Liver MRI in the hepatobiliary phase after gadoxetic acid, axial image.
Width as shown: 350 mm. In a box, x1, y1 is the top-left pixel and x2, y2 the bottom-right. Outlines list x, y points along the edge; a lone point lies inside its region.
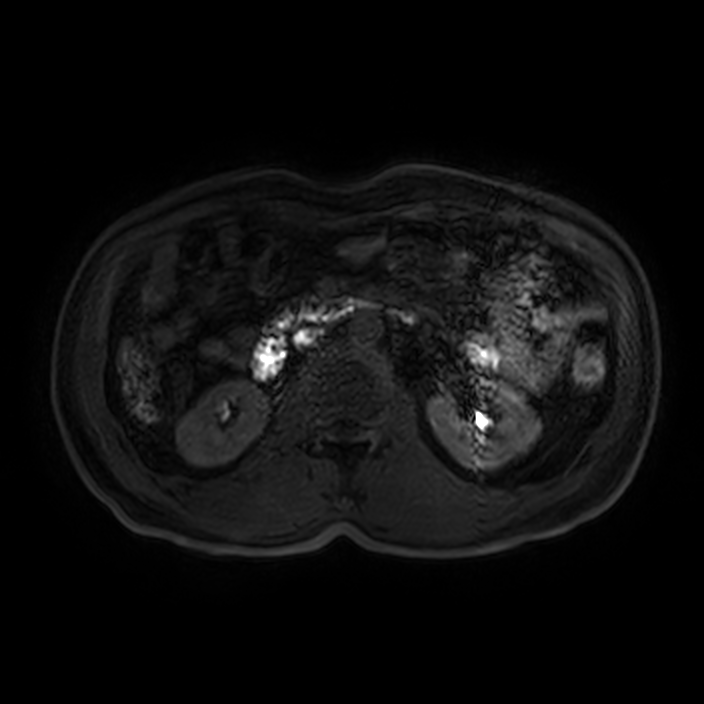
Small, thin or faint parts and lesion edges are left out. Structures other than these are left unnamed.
The right paraspinal musculature lies at outline 300,454 333,458 341,472 337,489 327,492 331,509 317,521 291,531 256,535 214,525 192,509 196,498 245,488 270,464. The left paraspinal musculature occupies outline 392,454 419,460 450,484 505,502 507,513 489,527 465,535 408,537 388,531 366,517 366,500 372,494 362,487 358,468 366,458 383,460.